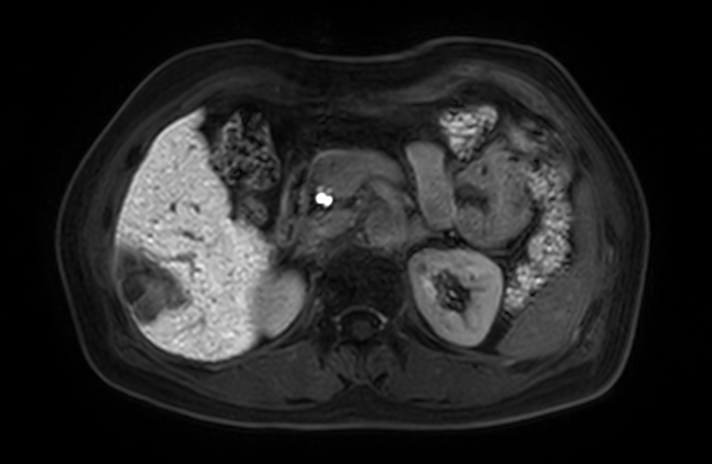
Gd-EOB-DTPA MRI, hepatobiliary phase, before liver resection, transverse slice.
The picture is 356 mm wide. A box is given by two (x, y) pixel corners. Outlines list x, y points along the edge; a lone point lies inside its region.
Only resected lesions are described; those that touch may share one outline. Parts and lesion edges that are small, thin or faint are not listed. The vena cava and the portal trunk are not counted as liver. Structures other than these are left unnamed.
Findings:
- Liver: (116, 116)-(265, 359)
- Spleen: outline (578, 188) (589, 190) (597, 214) (595, 291) (569, 335) (553, 351) (542, 353) (541, 357) (508, 357) (502, 353) (500, 344) (512, 329) (514, 318) (548, 287) (550, 278) (565, 272) (578, 257) (578, 206) (574, 205) (574, 190)
- Right paraspinal musculature: (208, 344)-(357, 403)
- Left paraspinal musculature: (372, 344)-(525, 397)
- Liver lesion: (118, 244)-(191, 325); measuring 46 mm on this slice; hypointense to the surrounding liver